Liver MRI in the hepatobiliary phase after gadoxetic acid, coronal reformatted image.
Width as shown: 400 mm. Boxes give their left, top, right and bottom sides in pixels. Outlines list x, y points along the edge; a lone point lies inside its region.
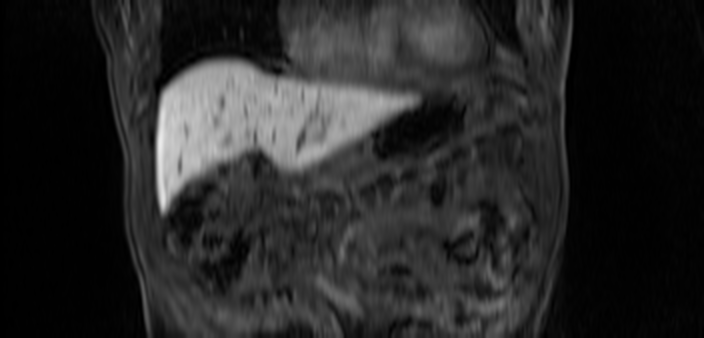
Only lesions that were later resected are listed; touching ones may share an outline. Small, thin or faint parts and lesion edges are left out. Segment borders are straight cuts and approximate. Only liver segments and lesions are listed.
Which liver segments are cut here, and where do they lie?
Segment 2 is seen at outline (312, 85) (410, 95) (417, 104) (405, 105) (389, 120) (377, 120) (374, 126) (291, 126) (290, 122) (308, 104). Segment 3 is seen at left=258, top=126, right=371, bottom=168. Segment 4 lies at outline (197, 63) (246, 63) (265, 79) (298, 79) (301, 85) (311, 85) (311, 93) (280, 136) (258, 142) (237, 157) (211, 163) (175, 190) (170, 159) (160, 151) (168, 143) (156, 136) (158, 101) (178, 74) (194, 69). Segment 5 occupies outline (154, 137) (162, 137) (163, 141) (167, 143) (167, 146) (161, 147) (159, 151) (164, 158) (169, 159) (173, 170) (171, 183) (175, 194) (171, 196) (168, 205) (160, 204).
This slice passes through no resected lesion.